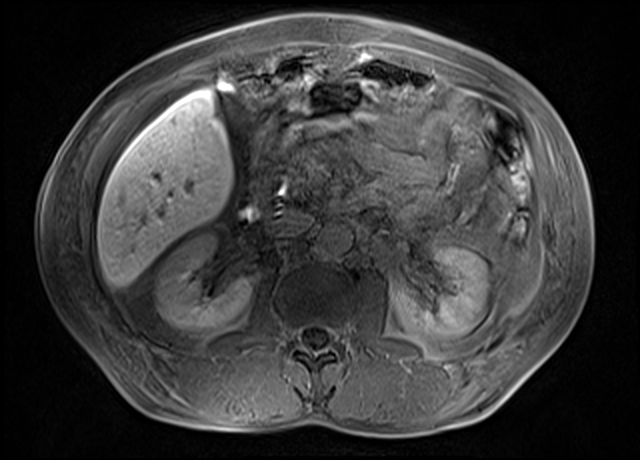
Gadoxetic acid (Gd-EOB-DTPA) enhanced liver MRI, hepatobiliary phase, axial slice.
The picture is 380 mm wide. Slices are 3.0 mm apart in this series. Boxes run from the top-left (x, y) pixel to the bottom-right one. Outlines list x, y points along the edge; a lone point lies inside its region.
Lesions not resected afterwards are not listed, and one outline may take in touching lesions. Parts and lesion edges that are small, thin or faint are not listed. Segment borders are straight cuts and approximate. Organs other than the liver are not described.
S5 lies at outline 194,92 211,94 213,117 223,128 227,140 231,185 221,207 191,195 154,193 110,181 118,160 130,144 168,108. S6 is seen at (98, 182) to (219, 285).
No lesion that was later resected is cut by this slice.